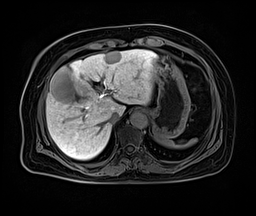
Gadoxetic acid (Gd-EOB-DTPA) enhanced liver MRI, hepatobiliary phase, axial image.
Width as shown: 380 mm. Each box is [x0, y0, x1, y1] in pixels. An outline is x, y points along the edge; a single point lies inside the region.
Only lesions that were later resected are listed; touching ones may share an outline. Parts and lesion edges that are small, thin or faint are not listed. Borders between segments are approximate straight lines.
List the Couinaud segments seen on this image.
Segments 1, 3, 4, 7 and 8.
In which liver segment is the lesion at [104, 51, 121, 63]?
Segment 3.
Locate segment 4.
Point (60, 71) and outline 79,60 83,61 90,75 94,80 90,79 89,83 95,92 102,97 109,97 113,101 110,103 109,108 85,100 77,93 71,78 71,64.
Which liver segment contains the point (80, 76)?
Segment 4.
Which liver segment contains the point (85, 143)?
Segment 7.
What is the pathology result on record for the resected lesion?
Liver fibrosis.